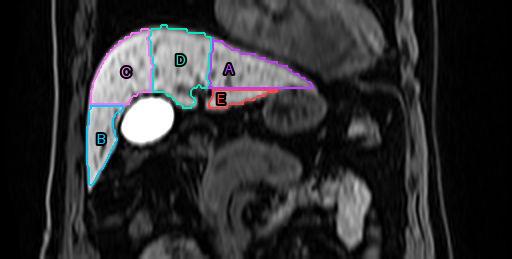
Liver MRI in the hepatobiliary phase after gadoxetic acid, coronal reformat, with regions outlined and lettered.
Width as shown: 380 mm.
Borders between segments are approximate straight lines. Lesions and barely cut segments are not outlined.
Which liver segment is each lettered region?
A: segment II (left lateral section, superior)
B: segment V (right anterior section, inferior)
C: segment VIII (right anterior section, superior)
D: segment IV (left medial section)
E: segment III (left lateral section, inferior)